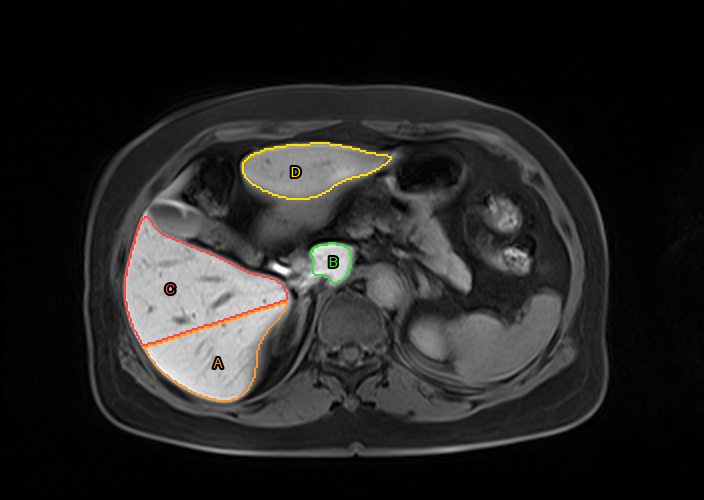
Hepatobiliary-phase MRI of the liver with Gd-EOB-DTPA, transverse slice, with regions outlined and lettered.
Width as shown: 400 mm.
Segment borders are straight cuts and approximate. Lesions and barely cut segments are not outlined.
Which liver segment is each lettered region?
A: segment VI
B: segment I
C: segment V
D: segment III